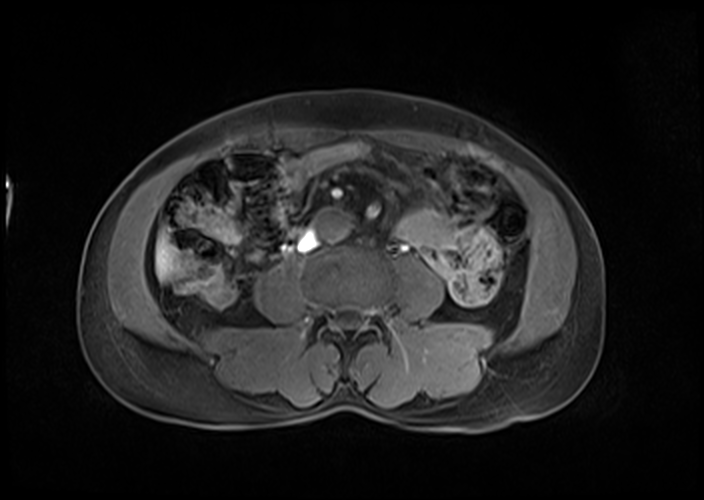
Gadoxetic acid (Gd-EOB-DTPA) enhanced liver MRI, hepatobiliary phase, transverse slice.
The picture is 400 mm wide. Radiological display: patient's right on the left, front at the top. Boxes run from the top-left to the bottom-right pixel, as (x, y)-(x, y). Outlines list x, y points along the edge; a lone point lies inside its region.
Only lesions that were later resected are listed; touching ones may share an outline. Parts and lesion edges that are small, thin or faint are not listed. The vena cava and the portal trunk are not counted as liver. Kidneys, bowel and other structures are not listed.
{"liver": "outline (158, 232) (167, 234) (167, 239) (175, 252) (173, 275) (167, 281) (160, 281) (156, 275) (156, 236)"}
No resected lesion lies on this slice.